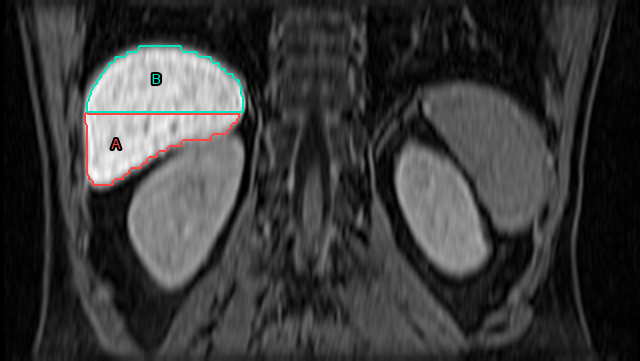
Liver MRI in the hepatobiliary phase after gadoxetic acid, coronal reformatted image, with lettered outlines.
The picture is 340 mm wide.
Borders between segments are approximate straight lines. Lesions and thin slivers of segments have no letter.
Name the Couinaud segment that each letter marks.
A: segment VI (right posterior section, inferior)
B: segment VII (right posterior section, superior)